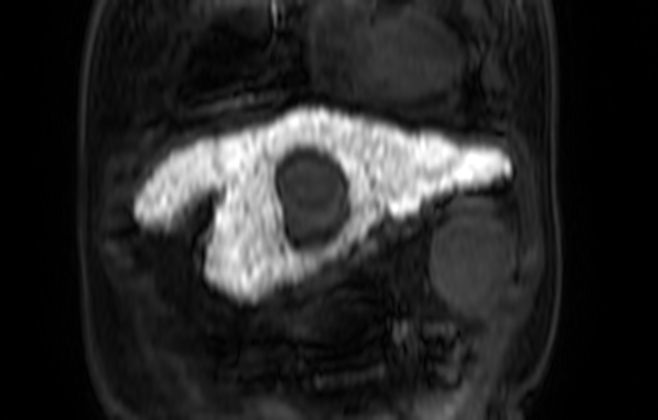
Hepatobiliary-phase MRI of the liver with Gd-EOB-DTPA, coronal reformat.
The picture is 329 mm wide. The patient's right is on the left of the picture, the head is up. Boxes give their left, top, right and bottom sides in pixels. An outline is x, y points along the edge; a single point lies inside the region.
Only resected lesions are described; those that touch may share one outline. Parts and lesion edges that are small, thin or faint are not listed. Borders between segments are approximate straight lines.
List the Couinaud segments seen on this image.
S2, S3 and S4.
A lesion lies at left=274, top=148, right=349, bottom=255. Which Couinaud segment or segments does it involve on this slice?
S3, extending into S2.
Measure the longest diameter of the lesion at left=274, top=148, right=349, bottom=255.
About 56 mm.
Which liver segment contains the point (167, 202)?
S4.
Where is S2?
left=224, top=104, right=511, bottom=179.
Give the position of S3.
Outline (224, 180) (495, 182) (437, 191) (451, 198) (421, 199) (425, 210) (416, 215) (381, 215) (385, 222) (340, 259) (247, 307) (215, 291) (202, 270).
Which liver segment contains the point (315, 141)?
S2.
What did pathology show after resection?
Hepatocellular carcinoma.